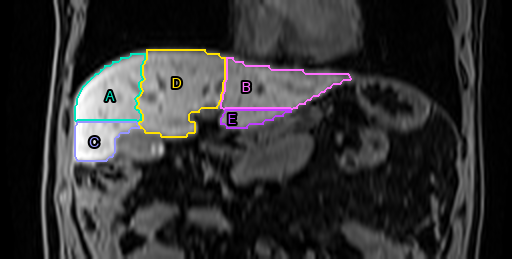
Gadoxetic acid (Gd-EOB-DTPA) enhanced liver MRI, hepatobiliary phase, coronal reformat, with lettered outlines.
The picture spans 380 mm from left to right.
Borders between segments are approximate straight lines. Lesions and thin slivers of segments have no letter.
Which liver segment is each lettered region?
A: segment VIII
B: segment II
C: segment V
D: segment IV
E: segment III